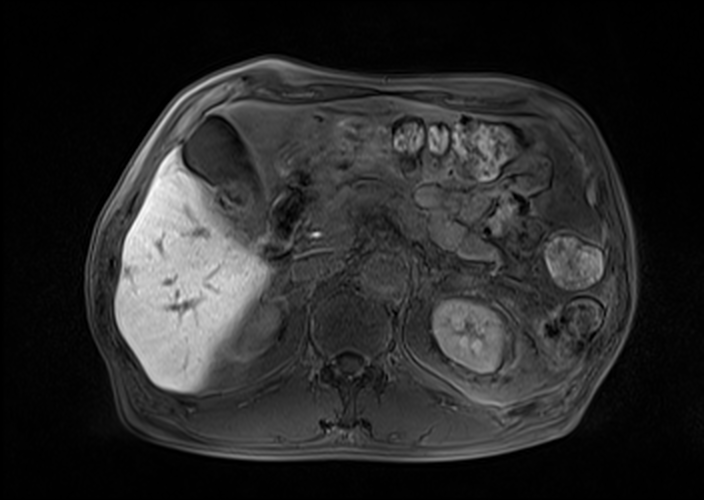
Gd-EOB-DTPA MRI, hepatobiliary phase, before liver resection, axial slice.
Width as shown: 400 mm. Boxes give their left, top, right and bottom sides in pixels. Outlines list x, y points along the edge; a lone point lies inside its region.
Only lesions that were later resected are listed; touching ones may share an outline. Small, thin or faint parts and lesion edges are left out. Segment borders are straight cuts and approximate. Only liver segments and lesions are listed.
Findings:
- Segment 5: outline (176, 146) (179, 146) (181, 167) (203, 188) (205, 209) (213, 223) (240, 248) (265, 264) (265, 279) (261, 283) (120, 283) (126, 232) (130, 231) (134, 218) (142, 209) (164, 156)
- Segment 6: outline (118, 284) (261, 284) (261, 289) (241, 310) (241, 317) (229, 335) (213, 350) (205, 381) (195, 391) (176, 391) (150, 381) (142, 362) (122, 335) (114, 315)
No resected lesion lies on this slice.